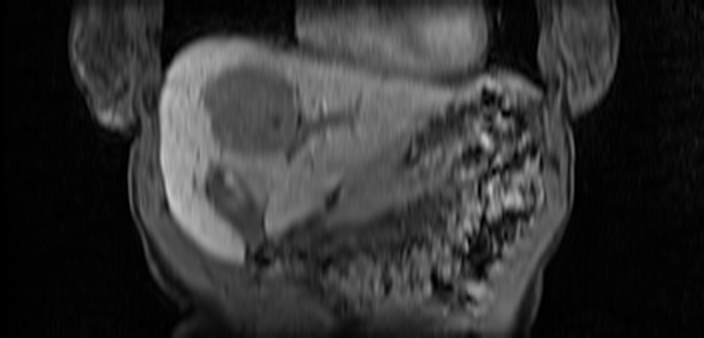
Gd-EOB-DTPA MRI, hepatobiliary phase, before liver resection, coronal reformatted image.
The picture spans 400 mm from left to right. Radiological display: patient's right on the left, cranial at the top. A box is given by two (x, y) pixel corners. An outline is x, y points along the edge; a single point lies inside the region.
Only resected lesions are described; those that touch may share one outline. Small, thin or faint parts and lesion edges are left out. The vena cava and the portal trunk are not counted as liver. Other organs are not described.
Liver: (158, 42)-(447, 258). The hepatic lesion is seen at (204, 63)-(301, 157), measuring 63 mm on this slice, hypointense to the surrounding liver.